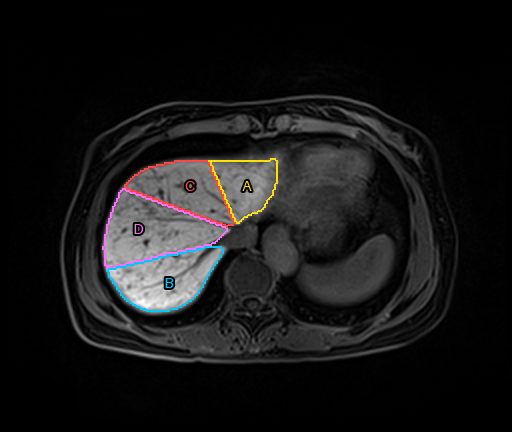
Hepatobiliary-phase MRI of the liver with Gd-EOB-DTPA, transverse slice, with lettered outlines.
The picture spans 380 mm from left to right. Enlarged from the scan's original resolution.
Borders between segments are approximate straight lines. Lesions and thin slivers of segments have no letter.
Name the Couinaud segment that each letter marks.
A: segment 2
B: segment 7
C: segment 4
D: segment 8